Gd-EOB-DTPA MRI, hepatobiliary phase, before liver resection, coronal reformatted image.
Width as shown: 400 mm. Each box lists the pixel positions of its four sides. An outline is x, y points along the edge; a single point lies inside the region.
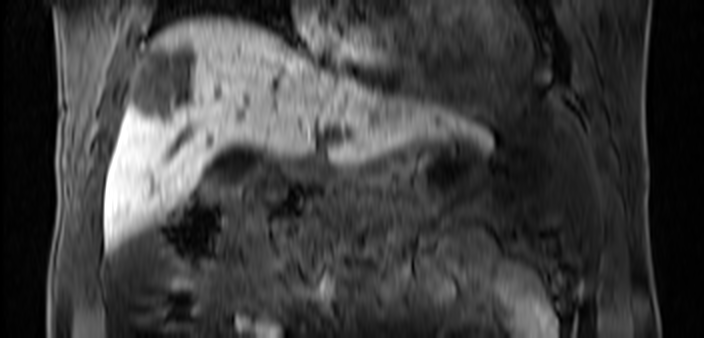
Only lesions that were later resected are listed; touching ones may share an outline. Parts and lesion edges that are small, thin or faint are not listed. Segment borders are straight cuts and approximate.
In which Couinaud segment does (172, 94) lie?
Couinaud segment VIII.
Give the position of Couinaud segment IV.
Outline (223, 26) (254, 26) (303, 63) (353, 80) (335, 83) (321, 101) (319, 125) (327, 135) (311, 157) (268, 157) (249, 142) (216, 146) (206, 122) (242, 98) (214, 83) (230, 70) (200, 46) (201, 37) (214, 37).
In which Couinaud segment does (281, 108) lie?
Couinaud segment IV.
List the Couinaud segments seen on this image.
Couinaud segments II, III, IV, V and VIII.
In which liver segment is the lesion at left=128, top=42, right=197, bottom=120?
Couinaud segment VIII.
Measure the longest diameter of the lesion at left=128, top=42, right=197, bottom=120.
About 54 mm.
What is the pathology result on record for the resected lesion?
Hepatocellular carcinoma.